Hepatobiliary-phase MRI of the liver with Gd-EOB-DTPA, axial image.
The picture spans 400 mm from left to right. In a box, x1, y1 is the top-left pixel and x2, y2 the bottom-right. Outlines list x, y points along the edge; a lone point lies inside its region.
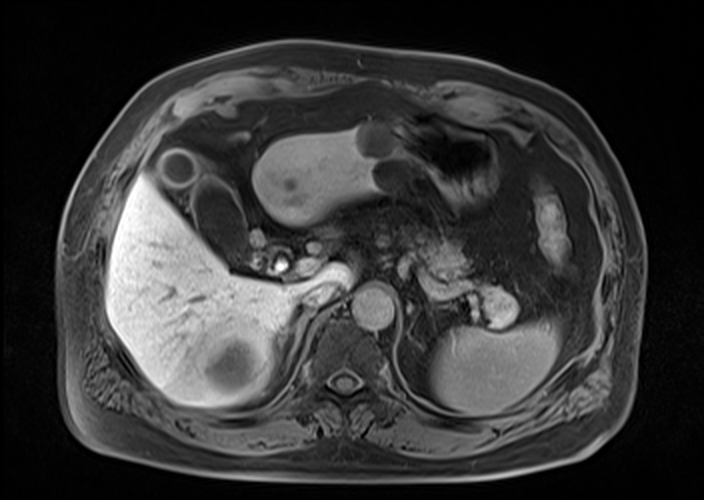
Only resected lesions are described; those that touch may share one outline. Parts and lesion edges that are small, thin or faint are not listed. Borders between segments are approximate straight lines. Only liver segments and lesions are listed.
Findings:
- Segment I (caudate lobe): x1=298 y1=262 x2=353 y2=293
- Segment III (left lateral section, inferior): x1=252 y1=122 x2=423 y2=227
- Segment V (right anterior section, inferior): outline 142,166 171,209 227,266 230,274 297,286 299,297 295,305 106,303 104,290 112,238 128,192
- Segment VI (right posterior section, inferior): x1=106 y1=304 x2=293 y2=407
- Focal liver lesion: x1=356 y1=122 x2=423 y2=197; located in segment III; measuring 48 mm on this slice; hypointense to the surrounding liver